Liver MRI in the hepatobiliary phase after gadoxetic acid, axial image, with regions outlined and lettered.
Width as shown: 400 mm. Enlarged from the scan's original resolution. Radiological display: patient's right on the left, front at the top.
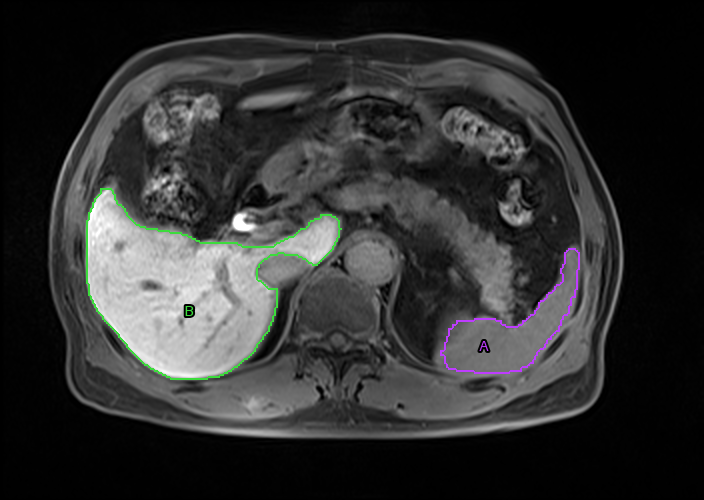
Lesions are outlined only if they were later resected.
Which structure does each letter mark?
A: spleen
B: liver